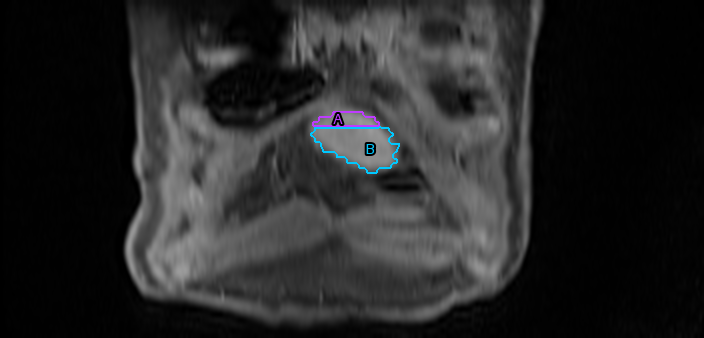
Preoperative liver MRI, hepatobiliary phase (gadoxetate), coronal reformat, with lettered outlines.
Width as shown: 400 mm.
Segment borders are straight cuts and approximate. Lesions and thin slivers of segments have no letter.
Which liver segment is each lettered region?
A: segment II
B: segment III